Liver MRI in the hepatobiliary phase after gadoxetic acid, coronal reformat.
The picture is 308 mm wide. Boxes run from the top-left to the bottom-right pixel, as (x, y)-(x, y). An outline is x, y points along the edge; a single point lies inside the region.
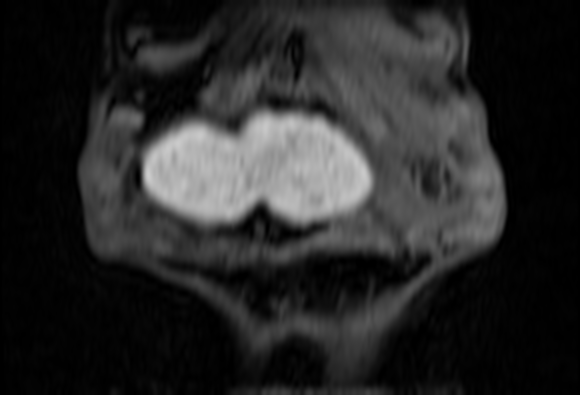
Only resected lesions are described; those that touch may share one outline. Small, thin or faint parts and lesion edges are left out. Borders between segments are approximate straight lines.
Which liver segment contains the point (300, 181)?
S3.
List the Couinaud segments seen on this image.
S2 and S3.
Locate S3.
Outline (161, 144) (348, 144) (367, 166) (369, 189) (350, 210) (309, 216) (306, 223) (279, 216) (262, 196) (242, 216) (217, 216) (214, 223) (205, 223) (202, 216) (175, 210) (172, 203) (163, 203) (146, 189) (146, 159).
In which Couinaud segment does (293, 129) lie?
S2.